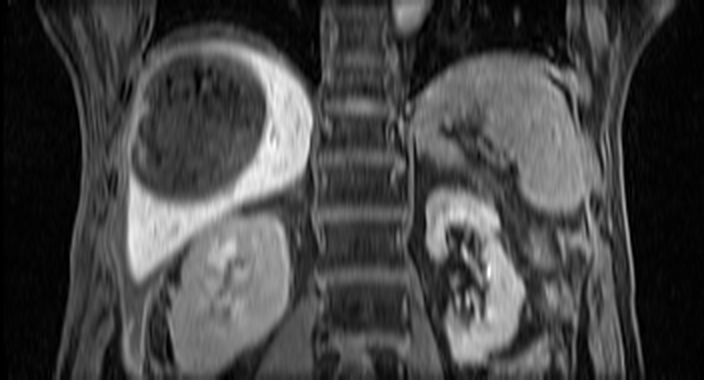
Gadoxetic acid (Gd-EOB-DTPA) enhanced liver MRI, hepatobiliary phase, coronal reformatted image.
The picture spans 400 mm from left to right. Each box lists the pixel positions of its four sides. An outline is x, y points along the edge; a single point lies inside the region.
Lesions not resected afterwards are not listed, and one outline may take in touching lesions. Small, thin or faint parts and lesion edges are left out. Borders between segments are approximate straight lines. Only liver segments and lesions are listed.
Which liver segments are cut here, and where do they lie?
Segment 6 lies at outline (128, 153) (305, 153) (305, 162) (297, 178) (270, 194) (257, 194) (254, 200) (238, 200) (199, 226) (168, 258) (137, 279) (128, 251) (132, 188). Segment 7 is seen at outline (215, 37) (242, 37) (263, 58) (287, 59) (283, 67) (301, 85) (311, 112) (306, 152) (126, 151) (132, 122) (138, 120) (138, 80) (150, 59) (179, 42) (212, 42). Hepatic lesion: outline (166, 48) (221, 48) (231, 58) (250, 58) (253, 72) (263, 80) (269, 125) (255, 149) (257, 162) (218, 200) (165, 205) (152, 194) (139, 194) (132, 178) (128, 149) (138, 130) (138, 80) (158, 67), located in segment 7, partly also segment 6, longest diameter 99 mm here, darker than the surrounding parenchyma.